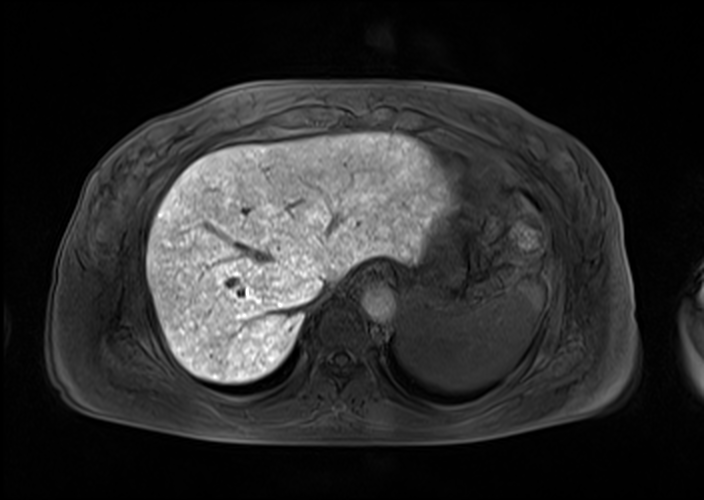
Gadoxetic acid (Gd-EOB-DTPA) enhanced liver MRI, hepatobiliary phase, transverse slice.
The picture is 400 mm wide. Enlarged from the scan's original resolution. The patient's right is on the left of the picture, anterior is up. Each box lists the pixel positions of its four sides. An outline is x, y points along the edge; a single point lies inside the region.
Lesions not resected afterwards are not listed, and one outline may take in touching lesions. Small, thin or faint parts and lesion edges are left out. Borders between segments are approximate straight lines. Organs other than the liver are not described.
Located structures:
- S1: outline (330, 262) (345, 262) (351, 266) (351, 269) (335, 281) (324, 279) (322, 277) (322, 270)
- S2: outline (368, 132) (415, 138) (433, 148) (441, 163) (453, 174) (455, 205) (441, 220) (425, 251) (415, 261) (404, 263) (383, 255) (366, 259) (355, 267) (345, 261) (332, 261) (328, 136)
- S4: outline (310, 136) (327, 136) (329, 140) (327, 217) (331, 261) (321, 270) (321, 275) (160, 207) (164, 194) (176, 178) (192, 162) (212, 150)
- S7: outline (284, 308) (291, 308) (292, 312) (305, 310) (295, 343) (281, 365) (249, 383) (226, 385) (194, 375) (174, 355) (164, 333)
- S8: outline (158, 206) (321, 276) (321, 291) (303, 305) (164, 331) (156, 319) (146, 281) (148, 230)
This slice passes through no resected lesion.